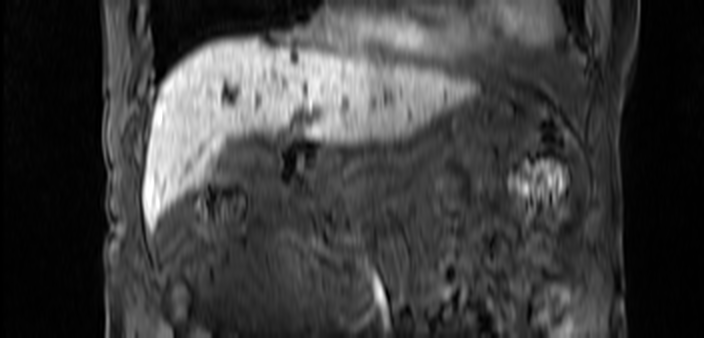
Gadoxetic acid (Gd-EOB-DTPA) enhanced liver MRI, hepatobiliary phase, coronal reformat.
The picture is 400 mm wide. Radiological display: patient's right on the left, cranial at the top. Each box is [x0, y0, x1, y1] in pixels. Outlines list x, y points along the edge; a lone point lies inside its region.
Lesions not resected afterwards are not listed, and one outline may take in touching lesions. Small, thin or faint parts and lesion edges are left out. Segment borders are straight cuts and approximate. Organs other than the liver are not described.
Anatomy and findings:
- Segment II: (356, 89)
- Segment III: (344, 131)
- Segment IV: (286, 80)
- Segment V: (176, 161)
- Segment VIII: (211, 91)
This slice passes through no resected lesion.